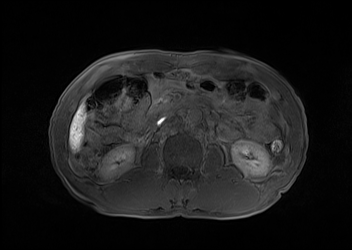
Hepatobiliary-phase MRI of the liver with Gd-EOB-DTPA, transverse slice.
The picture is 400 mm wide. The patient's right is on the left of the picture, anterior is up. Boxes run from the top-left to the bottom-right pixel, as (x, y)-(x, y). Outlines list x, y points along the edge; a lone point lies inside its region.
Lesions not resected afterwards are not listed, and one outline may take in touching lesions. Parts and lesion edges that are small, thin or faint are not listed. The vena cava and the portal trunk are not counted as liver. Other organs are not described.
The liver lies at outline (85, 102) (86, 117) (82, 131) (82, 142) (79, 151) (77, 153) (72, 153) (69, 144) (70, 125) (78, 107). The right paraspinal muscle group (erector spinae) is seen at (145, 194). The left paraspinal muscle group (erector spinae) occupies outline (218, 182) (251, 185) (256, 191) (253, 203) (244, 209) (231, 212) (202, 210) (196, 208) (189, 209) (187, 207) (186, 205) (189, 200) (187, 198) (184, 199) (182, 196) (182, 189) (185, 186) (196, 189) (200, 184) (211, 185).
This slice passes through no resected lesion.